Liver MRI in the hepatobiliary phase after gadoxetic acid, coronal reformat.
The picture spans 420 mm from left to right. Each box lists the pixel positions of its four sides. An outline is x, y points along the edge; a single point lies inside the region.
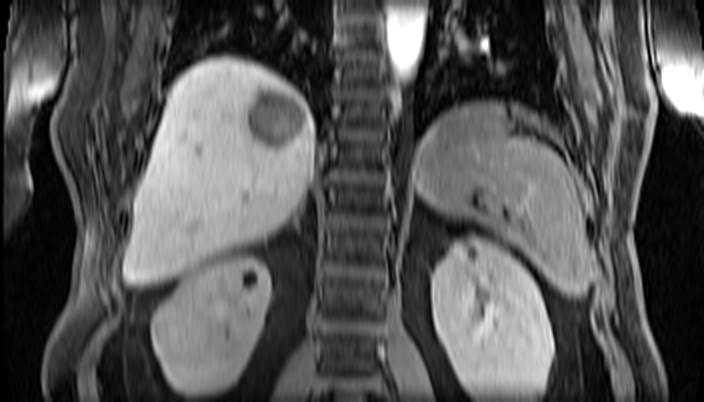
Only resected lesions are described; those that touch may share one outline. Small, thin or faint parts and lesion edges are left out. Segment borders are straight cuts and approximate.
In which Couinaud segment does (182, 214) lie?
Segment VI.
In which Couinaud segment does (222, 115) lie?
Segment VII.
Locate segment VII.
Outline (201, 65) (246, 65) (248, 70) (262, 70) (272, 80) (280, 80) (282, 85) (298, 95) (311, 116) (311, 164) (151, 165) (152, 147) (174, 86) (179, 85) (191, 70) (199, 70).
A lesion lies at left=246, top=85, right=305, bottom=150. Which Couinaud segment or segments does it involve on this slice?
Segment VII.
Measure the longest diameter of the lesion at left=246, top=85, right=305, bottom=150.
About 41 mm.
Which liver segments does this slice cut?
Segments VI and VII.